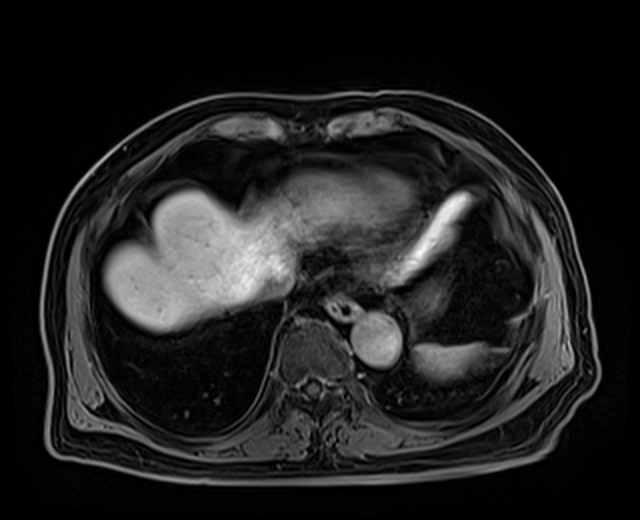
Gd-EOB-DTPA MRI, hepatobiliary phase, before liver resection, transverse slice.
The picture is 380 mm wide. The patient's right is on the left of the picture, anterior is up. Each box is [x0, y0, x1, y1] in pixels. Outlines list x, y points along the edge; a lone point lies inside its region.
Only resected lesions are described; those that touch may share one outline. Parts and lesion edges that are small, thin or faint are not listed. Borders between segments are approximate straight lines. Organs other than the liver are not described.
Segment 2 lies at (294, 238) and (440, 233). Segment 4 lies at (254, 239). Segment 8 is seen at (180, 268).